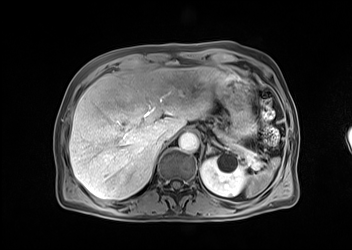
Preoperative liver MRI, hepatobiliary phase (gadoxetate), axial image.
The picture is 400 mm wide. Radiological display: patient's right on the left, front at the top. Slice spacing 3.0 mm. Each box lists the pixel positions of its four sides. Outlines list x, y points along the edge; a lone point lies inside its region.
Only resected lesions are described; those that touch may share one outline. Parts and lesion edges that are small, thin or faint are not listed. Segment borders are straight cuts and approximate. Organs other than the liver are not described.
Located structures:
- Segment I: outline (164, 117) (178, 117) (185, 120) (185, 123) (169, 137) (163, 134) (158, 135) (153, 128) (153, 125) (156, 121) (163, 119)
- Segment III: outline (197, 67) (214, 68) (220, 72) (220, 75) (208, 87) (208, 107) (202, 114) (192, 119) (186, 120) (178, 116) (167, 114) (159, 105) (158, 74) (156, 71) (159, 69) (190, 69)
- Segment IV: outline (141, 71) (156, 72) (158, 105) (151, 112) (140, 118) (88, 89) (96, 81) (104, 76) (120, 76)
- Segment VII: outline (153, 141) (156, 141) (158, 144) (158, 149) (152, 163) (150, 176) (138, 190) (126, 197) (118, 199) (97, 196) (75, 175) (72, 161)
- Segment VIII: outline (87, 90) (138, 118) (145, 128) (153, 129) (158, 136) (157, 138) (152, 141) (71, 161) (70, 144) (74, 116) (78, 103)